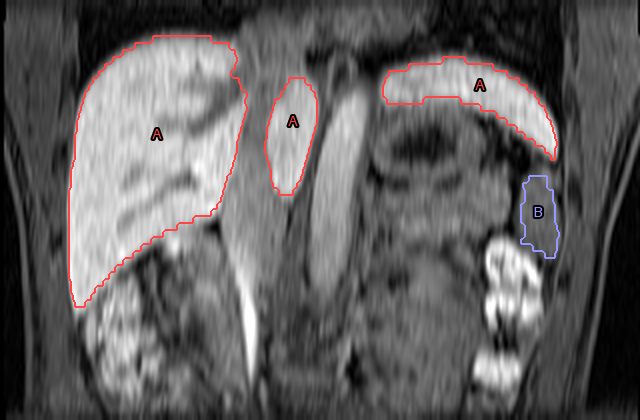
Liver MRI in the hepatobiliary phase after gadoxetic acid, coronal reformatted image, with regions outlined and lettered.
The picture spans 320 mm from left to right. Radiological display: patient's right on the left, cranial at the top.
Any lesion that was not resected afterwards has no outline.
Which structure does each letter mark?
A: liver
B: spleen